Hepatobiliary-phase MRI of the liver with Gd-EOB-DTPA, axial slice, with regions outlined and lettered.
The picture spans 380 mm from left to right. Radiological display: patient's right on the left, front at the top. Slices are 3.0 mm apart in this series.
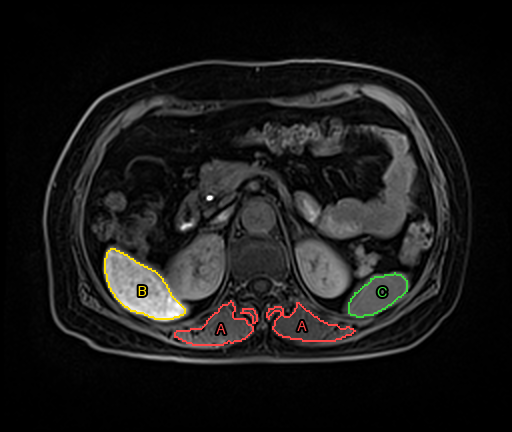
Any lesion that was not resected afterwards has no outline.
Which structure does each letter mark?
A: paraspinal musculature
B: liver
C: spleen